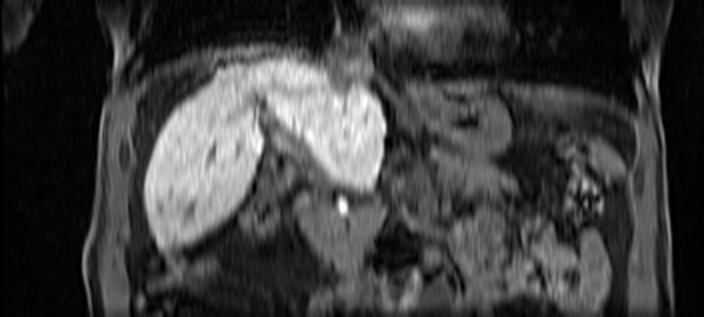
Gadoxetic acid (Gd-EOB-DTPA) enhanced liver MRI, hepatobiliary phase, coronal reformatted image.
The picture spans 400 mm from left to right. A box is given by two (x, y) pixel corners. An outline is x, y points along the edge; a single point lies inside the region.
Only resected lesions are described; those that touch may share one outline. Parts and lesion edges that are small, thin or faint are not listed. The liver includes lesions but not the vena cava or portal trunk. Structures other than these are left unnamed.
{"liver": "outline (253, 53) (290, 53) (322, 74) (333, 95) (346, 95) (353, 79) (365, 80) (385, 122) (375, 183) (370, 189) (331, 184) (304, 128) (287, 128) (298, 136) (275, 136) (272, 128) (286, 122) (274, 116) (253, 128) (265, 135) (251, 183) (233, 209) (192, 242) (159, 253) (144, 186) (160, 133) (219, 69)", "spleen": "(592, 143)-(623, 173)"}